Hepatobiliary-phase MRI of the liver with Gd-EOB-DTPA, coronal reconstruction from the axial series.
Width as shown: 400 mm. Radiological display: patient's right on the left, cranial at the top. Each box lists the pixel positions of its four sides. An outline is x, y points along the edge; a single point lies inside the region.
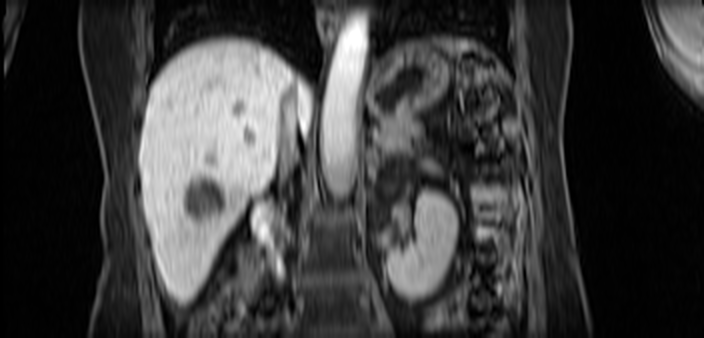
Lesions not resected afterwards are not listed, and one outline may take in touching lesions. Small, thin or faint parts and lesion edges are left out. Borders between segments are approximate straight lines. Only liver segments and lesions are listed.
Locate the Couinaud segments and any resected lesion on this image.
Segment I occupies left=298, top=79, right=311, bottom=136. Segment VI lies at left=138, top=132, right=277, bottom=305. Segment VII: left=142, top=37, right=293, bottom=131.
No resected lesion lies on this slice.